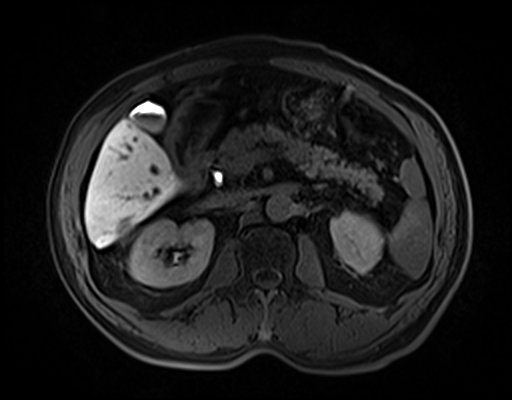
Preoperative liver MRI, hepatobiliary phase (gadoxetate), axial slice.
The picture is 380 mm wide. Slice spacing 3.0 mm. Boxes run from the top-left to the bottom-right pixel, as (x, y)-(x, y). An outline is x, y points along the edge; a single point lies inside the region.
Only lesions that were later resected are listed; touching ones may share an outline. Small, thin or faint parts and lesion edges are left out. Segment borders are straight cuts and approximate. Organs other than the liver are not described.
{"S5": "outline (120, 122) (127, 122) (130, 126) (145, 132) (163, 150) (169, 160) (171, 173) (177, 180) (173, 189) (88, 195) (90, 178) (100, 150) (108, 134)", "S6": "outline (160, 190) (173, 190) (173, 193) (143, 219) (134, 223) (123, 235) (101, 247) (90, 239) (86, 227) (86, 198) (90, 194) (137, 194)", "liver lesion": "outline (126, 218) (129, 218) (133, 222) (133, 225) (129, 229) (126, 229) (125, 231) (120, 231) (119, 233) (116, 233) (116, 228) (118, 227) (118, 224) (122, 220) (125, 220); located in S6; 15 mm across on this slice; darker than the surrounding parenchyma"}